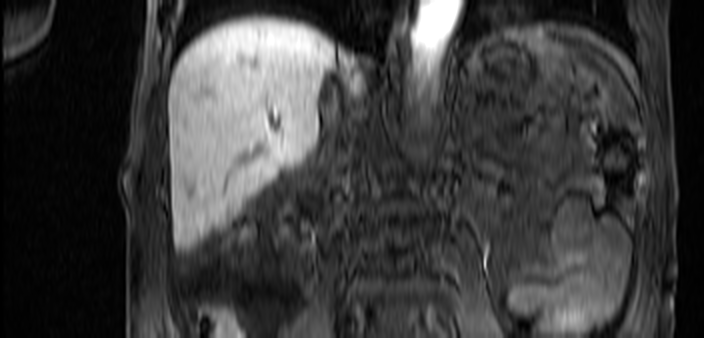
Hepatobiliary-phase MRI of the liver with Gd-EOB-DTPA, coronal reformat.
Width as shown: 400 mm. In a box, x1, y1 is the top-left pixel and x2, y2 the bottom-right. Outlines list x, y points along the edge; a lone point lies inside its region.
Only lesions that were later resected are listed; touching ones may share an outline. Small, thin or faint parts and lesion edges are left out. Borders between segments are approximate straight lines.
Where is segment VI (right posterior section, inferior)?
x1=168 y1=127 x2=315 y2=252.
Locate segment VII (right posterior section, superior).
x1=168 y1=16 x2=335 y2=126.
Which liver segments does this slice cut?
Segments VI and VII.
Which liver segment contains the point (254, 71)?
Segment VII (right posterior section, superior).